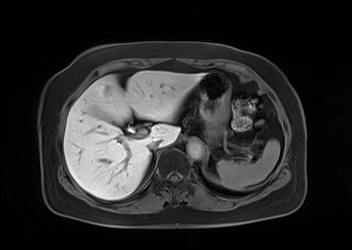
Gadoxetic acid (Gd-EOB-DTPA) enhanced liver MRI, hepatobiliary phase, axial image.
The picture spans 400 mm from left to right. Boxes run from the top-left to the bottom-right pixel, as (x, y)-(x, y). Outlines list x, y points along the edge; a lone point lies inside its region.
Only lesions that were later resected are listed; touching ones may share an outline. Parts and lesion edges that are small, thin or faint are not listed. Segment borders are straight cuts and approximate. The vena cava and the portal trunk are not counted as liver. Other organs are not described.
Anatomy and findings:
- Liver: (64, 71)-(206, 199)
- Spleen: outline (272, 140) (278, 142) (279, 152) (272, 168) (260, 180) (236, 188) (232, 188) (231, 186) (224, 184) (218, 172) (218, 164) (220, 161) (232, 162) (233, 164) (255, 164) (263, 156) (266, 144)
This slice passes through no resected lesion.